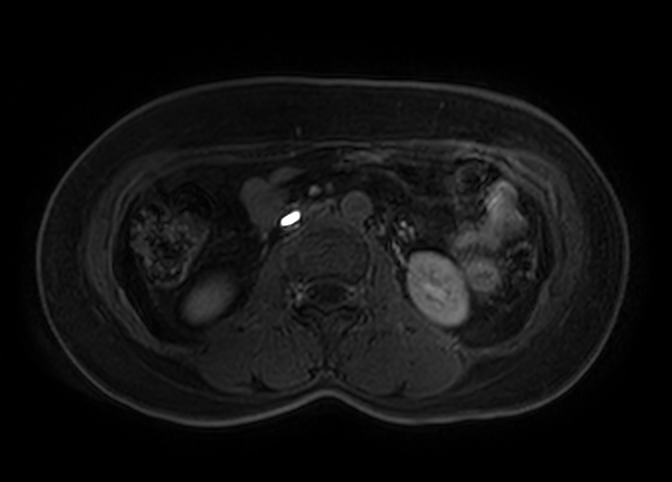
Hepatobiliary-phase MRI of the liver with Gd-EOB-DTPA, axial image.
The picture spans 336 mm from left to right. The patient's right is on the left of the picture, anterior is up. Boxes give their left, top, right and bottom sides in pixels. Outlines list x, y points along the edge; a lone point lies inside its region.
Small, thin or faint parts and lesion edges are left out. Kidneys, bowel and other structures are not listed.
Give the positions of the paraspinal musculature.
The right paraspinal musculature is seen at left=200, top=320, right=321, bottom=397. The left paraspinal musculature occupies left=344, top=330, right=463, bottom=401.